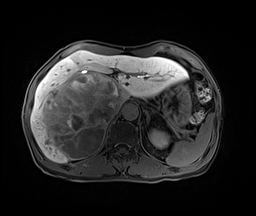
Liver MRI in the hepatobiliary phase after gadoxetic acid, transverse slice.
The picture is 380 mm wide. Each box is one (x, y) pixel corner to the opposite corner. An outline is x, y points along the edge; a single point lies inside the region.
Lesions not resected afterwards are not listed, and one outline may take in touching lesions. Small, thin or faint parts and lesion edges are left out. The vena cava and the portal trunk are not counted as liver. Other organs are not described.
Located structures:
- Liver: outline 80,51 94,52 99,55 166,58 182,66 188,73 188,78 166,85 149,97 130,95 126,100 118,103 113,116 105,128 100,145 94,151 70,161 58,161 47,156 42,150 31,130 30,115 37,86 60,61
- Spleen: outline 211,113 213,114 213,119 210,134 200,155 184,165 169,165 167,163 167,158 175,146 182,141 188,141 191,143 194,141 207,117
- Liver lesion: outline 87,72 99,72 115,80 119,88 119,100 107,123 104,126 104,133 100,145 95,150 83,156 65,156 49,137 47,131 48,109 53,99 59,94 76,74; 136 mm across on this slice; darker than the surrounding parenchyma